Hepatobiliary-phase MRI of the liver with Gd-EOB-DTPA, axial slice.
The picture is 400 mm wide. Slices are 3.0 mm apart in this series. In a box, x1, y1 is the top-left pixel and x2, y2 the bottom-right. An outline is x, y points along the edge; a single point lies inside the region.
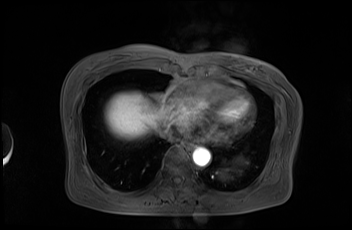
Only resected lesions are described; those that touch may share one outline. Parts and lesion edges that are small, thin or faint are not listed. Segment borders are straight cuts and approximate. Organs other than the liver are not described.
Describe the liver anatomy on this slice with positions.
Segment 4 lies at outline 125,90 129,90 130,91 135,91 136,92 138,92 143,97 144,97 149,102 149,104 152,108 152,110 153,111 153,116 152,116 138,103 137,103 124,91 123,91. Segment 8 occupies outline 119,91 124,92 153,117 152,127 148,130 146,134 139,138 131,139 118,137 111,133 106,124 105,105 109,98.
No resected lesion lies on this slice.